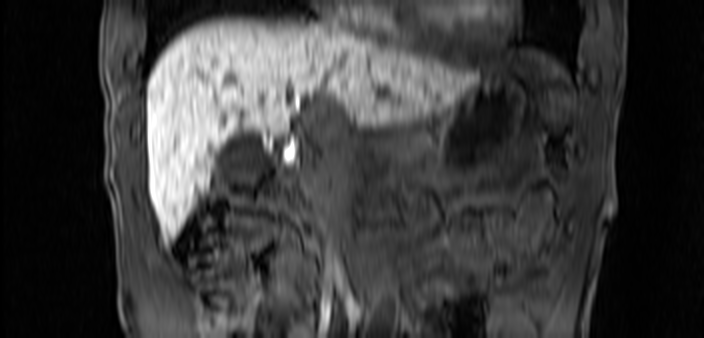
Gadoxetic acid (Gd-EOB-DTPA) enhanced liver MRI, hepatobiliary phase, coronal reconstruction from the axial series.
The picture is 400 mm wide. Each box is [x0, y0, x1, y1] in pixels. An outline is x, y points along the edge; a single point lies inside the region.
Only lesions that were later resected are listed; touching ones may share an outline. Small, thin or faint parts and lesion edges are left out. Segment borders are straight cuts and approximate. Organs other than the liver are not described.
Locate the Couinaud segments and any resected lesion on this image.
Segment II occupies outline 343,37 372,37 373,48 401,48 415,58 440,58 449,69 479,77 450,110 437,110 435,115 314,115 328,85 340,72 336,64 344,56 338,51 344,46. Segment III: outline 313,116 438,116 439,120 411,120 408,126 381,126 378,131 345,131 340,142 315,142 316,128 310,125. Segment IV lies at outline 250,21 298,21 351,33 341,38 339,72 311,120 293,120 288,136 242,131 238,120 250,109 242,101 260,83 262,64 270,61. Segment V: [146, 132, 233, 246]. Segment VIII occupies outline 221,16 248,16 259,38 257,46 269,59 261,64 259,83 241,101 249,107 237,117 241,131 146,131 144,85 158,54 187,26 201,26 203,21 218,21. The lesion lies at [310, 95, 351, 142], lying in segments II and III, measuring 30 mm on this slice, hypointense to the surrounding liver.